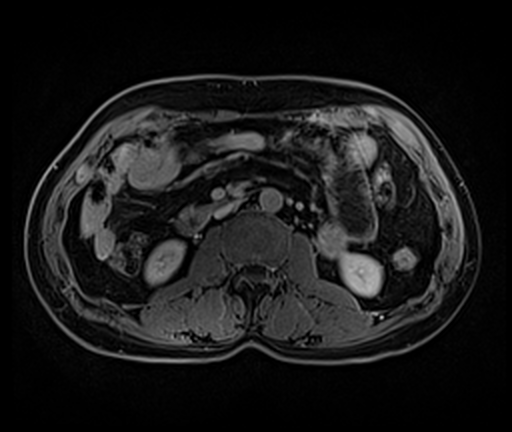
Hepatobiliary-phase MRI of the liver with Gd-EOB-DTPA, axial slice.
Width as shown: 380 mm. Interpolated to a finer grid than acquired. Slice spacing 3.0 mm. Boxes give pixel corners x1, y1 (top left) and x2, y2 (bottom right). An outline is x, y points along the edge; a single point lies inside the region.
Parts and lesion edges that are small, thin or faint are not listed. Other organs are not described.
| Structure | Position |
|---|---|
| right paraspinal muscle group | outline 198,290 204,296 208,292 221,292 222,300 241,300 243,315 241,323 235,324 237,331 233,337 214,339 190,329 168,339 146,329 142,316 148,308 157,308 172,300 193,300 |
| left paraspinal muscle group | outline 286,292 297,292 328,308 339,308 367,316 369,331 359,337 337,343 324,343 324,338 319,333 312,333 309,329 297,337 268,337 260,323 258,302 266,296 281,300 286,297 |